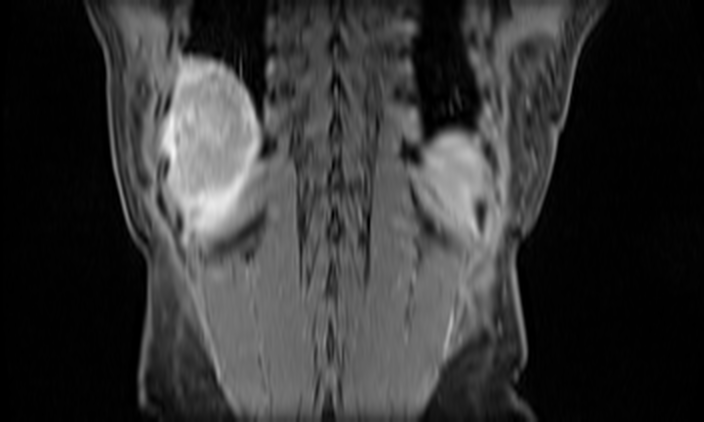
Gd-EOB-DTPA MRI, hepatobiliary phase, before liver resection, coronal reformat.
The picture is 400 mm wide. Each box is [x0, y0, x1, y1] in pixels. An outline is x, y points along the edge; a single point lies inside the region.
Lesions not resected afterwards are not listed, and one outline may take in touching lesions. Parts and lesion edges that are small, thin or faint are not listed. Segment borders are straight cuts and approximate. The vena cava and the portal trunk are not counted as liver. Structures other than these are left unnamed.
The liver is seen at [160, 53, 261, 236]. The spleen occupies [440, 148, 473, 199].